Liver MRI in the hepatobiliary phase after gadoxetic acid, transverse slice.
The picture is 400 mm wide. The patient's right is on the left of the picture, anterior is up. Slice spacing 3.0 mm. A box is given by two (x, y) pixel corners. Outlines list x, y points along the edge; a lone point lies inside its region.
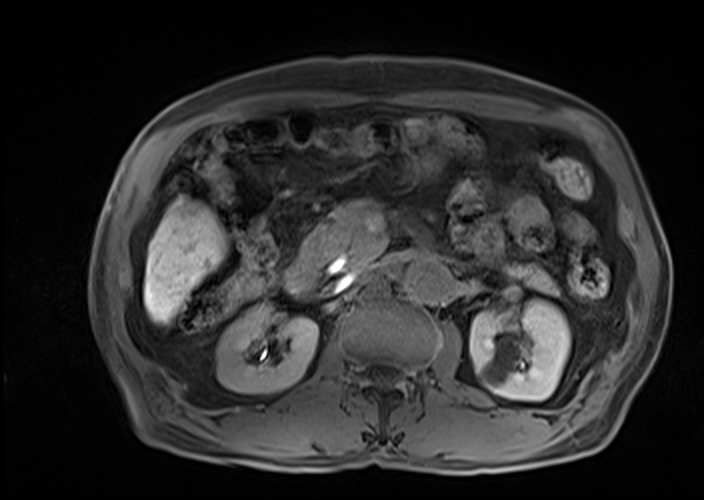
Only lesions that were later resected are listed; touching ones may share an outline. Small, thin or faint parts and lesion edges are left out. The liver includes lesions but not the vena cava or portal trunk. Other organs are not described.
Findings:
- Liver: (146, 200)-(223, 321)
- Right back muscle group (paraspinal): (218, 398)-(375, 453)
- Left back muscle group (paraspinal): (388, 400)-(547, 457)
No lesion that was later resected is cut by this slice.